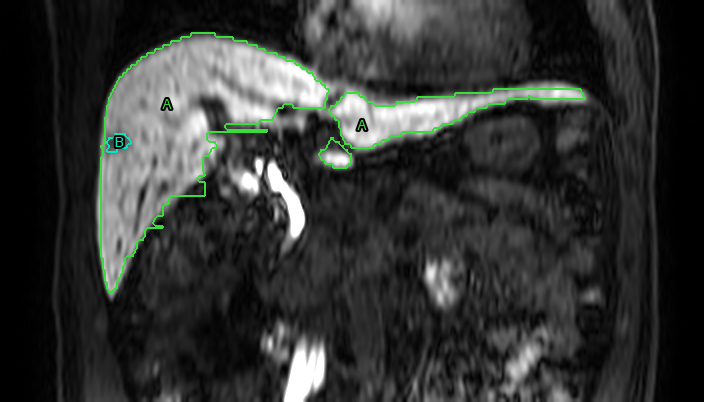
Hepatobiliary-phase MRI of the liver with Gd-EOB-DTPA, coronal reformatted image, with lettered outlines.
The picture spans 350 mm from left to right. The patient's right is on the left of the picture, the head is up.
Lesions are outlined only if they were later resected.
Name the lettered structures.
A: liver
B: focal liver lesion (later resected)